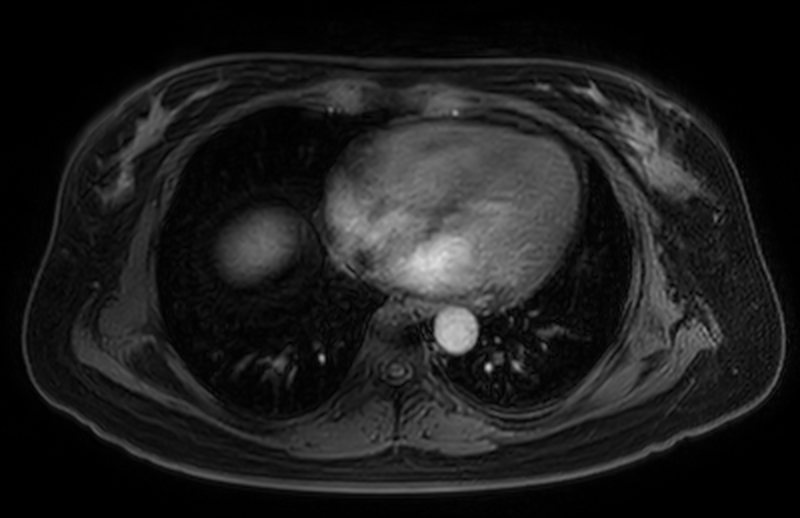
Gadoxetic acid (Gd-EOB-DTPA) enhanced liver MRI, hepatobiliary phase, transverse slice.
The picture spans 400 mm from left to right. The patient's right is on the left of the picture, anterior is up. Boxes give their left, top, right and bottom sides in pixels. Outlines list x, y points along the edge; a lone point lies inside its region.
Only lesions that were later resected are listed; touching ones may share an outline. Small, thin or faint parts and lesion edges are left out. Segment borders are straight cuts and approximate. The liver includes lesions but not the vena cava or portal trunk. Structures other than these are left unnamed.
{"liver": "left=224, top=220, right=285, bottom=273"}
No resected lesion lies on this slice.